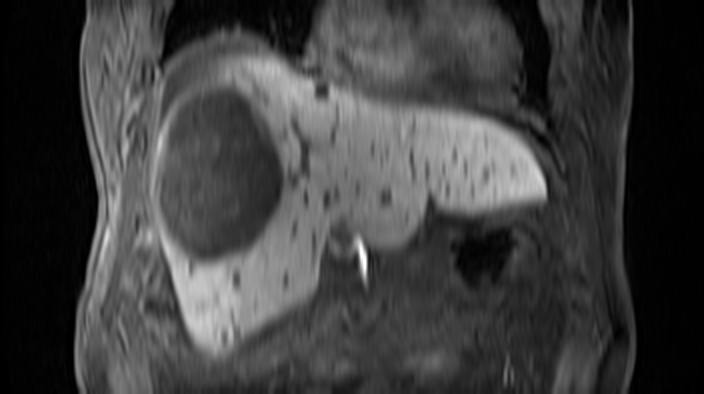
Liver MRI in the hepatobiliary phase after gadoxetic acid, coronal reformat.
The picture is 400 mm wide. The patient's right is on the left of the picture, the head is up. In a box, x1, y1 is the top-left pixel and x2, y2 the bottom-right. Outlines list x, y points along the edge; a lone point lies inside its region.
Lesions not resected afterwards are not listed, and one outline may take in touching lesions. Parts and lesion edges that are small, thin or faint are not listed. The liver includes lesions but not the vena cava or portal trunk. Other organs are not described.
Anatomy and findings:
- Liver: outline 215,25 258,31 283,68 334,80 371,105 496,117 539,161 545,201 447,214 429,190 404,245 333,227 313,300 251,331 232,356 205,356 186,330 146,180 160,118 182,90 174,81 192,66 176,50
- Hepatic lesion: x1=156 y1=74 x2=287 y2=270; 112 mm across on this slice; hypointense relative to the liver